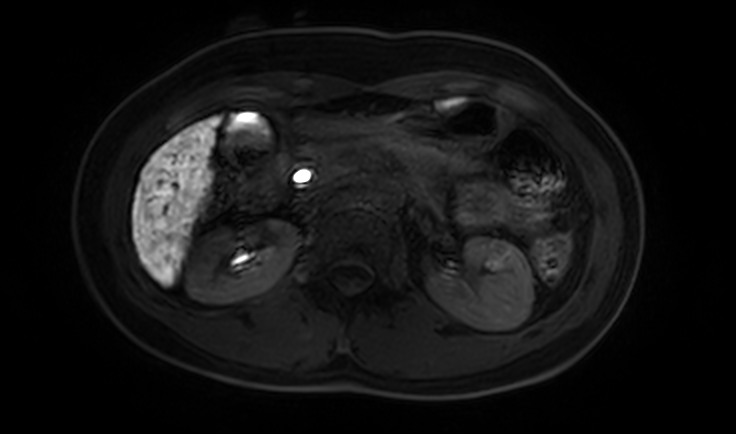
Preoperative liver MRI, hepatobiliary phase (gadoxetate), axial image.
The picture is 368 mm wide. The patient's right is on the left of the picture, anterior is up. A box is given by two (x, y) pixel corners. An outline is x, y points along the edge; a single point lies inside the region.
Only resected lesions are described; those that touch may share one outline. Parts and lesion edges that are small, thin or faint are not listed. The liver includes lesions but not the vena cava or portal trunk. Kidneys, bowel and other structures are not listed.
Findings:
- Liver: (130, 118)-(217, 287)
- Right paraspinal musculature: (196, 290)-(343, 365)
- Left paraspinal musculature: (352, 302)-(503, 373)
No lesion that was later resected is cut by this slice.